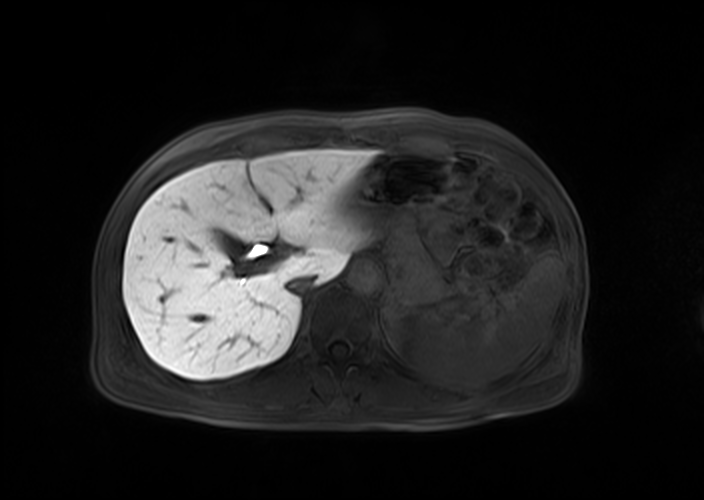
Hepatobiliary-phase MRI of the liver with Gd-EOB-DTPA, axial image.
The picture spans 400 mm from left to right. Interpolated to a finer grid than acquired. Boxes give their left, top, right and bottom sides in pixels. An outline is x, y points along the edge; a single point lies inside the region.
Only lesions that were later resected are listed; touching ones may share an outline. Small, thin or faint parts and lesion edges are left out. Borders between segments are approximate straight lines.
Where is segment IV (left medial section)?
Outline (222, 158) (241, 160) (248, 180) (249, 164) (253, 183) (265, 200) (261, 200) (261, 205) (273, 214) (281, 235) (265, 241) (244, 241) (220, 233) (176, 201) (164, 187) (174, 176).
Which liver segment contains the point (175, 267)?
Segment V (right anterior section, inferior).
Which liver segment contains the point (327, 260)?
Segment I (caudate lobe).
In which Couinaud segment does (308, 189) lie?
Segment III (left lateral section, inferior).
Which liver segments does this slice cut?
Segments I, III, IV, V and VI.